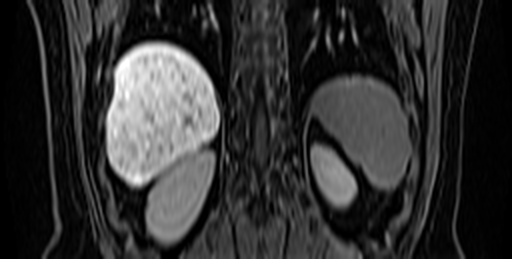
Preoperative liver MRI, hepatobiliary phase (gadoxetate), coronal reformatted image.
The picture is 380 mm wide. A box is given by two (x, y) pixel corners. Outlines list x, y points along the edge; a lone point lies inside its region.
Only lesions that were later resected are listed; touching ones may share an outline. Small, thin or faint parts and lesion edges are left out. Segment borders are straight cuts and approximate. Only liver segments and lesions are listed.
S6 occupies outline (114, 89) (212, 89) (219, 124) (213, 136) (204, 145) (198, 145) (188, 153) (180, 153) (144, 185) (131, 185) (116, 172) (108, 156) (106, 122) (108, 110) (114, 99). S7 lies at outline (138, 45) (173, 45) (175, 49) (181, 49) (201, 65) (211, 82) (211, 88) (114, 88) (114, 74) (122, 57).
No lesion that was later resected is cut by this slice.